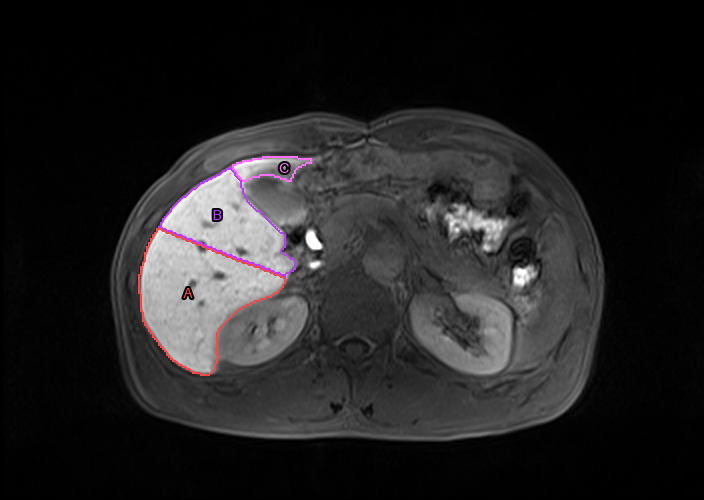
Gd-EOB-DTPA MRI, hepatobiliary phase, before liver resection, axial slice, with regions outlined and lettered.
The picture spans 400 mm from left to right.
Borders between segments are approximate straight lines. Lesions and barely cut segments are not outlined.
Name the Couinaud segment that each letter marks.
A: segment VI
B: segment V
C: segment IV